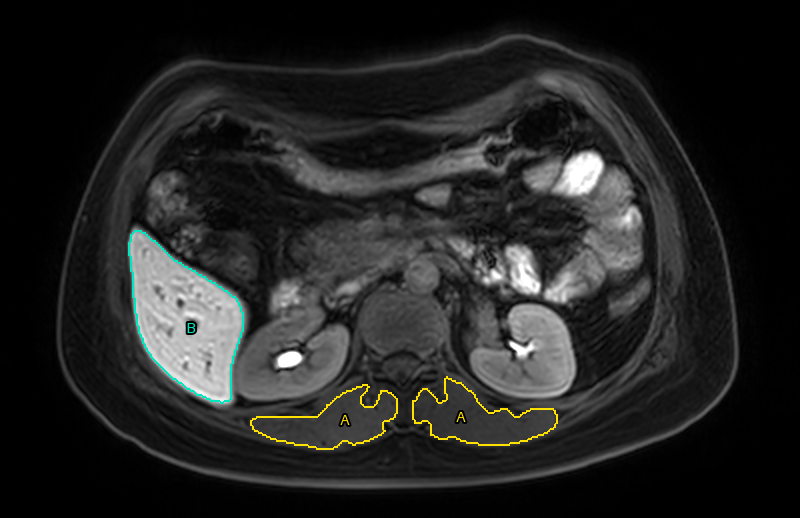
Hepatobiliary-phase MRI of the liver with Gd-EOB-DTPA, transverse slice, with regions outlined and lettered.
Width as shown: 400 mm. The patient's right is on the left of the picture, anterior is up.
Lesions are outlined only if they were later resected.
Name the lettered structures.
A: paraspinal musculature
B: liver